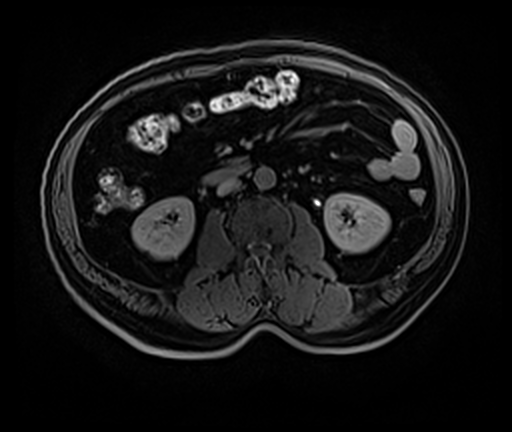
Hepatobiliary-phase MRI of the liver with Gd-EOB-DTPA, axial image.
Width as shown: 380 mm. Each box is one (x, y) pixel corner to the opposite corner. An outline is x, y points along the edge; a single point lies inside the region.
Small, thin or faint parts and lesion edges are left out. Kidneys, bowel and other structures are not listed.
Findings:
- Right paraspinal musculature: (178, 276) to (257, 331)
- Left paraspinal musculature: (272, 270) to (351, 329)